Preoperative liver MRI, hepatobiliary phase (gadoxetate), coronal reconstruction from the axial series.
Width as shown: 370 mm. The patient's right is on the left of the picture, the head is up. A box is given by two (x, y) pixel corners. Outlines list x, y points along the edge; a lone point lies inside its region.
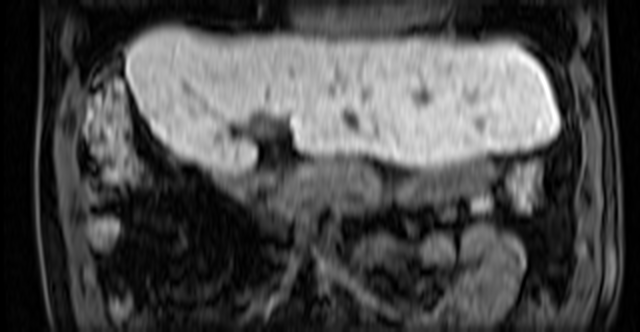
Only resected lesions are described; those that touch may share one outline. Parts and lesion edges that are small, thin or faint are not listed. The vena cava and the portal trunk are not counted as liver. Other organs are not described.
{"liver": "outline (157, 26) (311, 42) (404, 42) (407, 36) (459, 47) (513, 42) (543, 68) (557, 99) (557, 133) (542, 144) (485, 149) (450, 165) (401, 165) (383, 155) (305, 155) (290, 118) (253, 113) (245, 123) (231, 123) (225, 136) (251, 141) (253, 169) (211, 170) (155, 134) (132, 92) (126, 71) (132, 42)"}
No resected lesion lies on this slice.